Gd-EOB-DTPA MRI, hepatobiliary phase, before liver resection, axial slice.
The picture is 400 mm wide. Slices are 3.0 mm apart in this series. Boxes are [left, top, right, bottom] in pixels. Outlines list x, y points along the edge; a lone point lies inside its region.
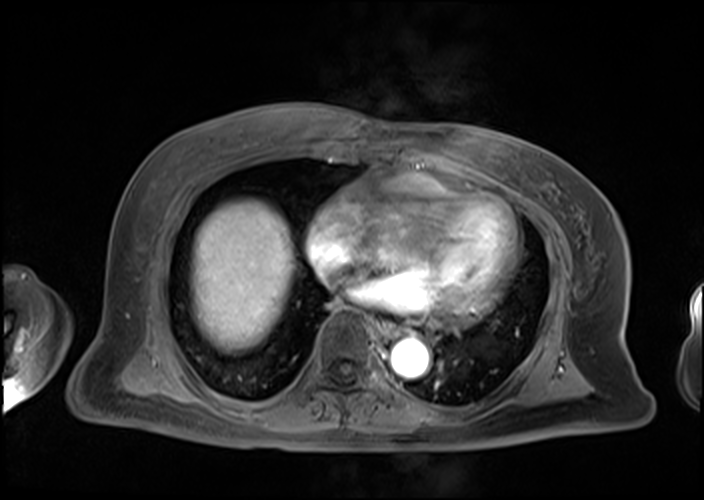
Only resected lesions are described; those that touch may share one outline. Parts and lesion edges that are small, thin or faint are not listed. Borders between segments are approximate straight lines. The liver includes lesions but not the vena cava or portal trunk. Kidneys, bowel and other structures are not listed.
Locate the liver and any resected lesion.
The liver occupies outline 246,202 261,204 279,222 287,244 287,275 285,289 267,329 255,341 230,345 218,341 198,315 200,244 206,226 216,214 231,208 232,204.